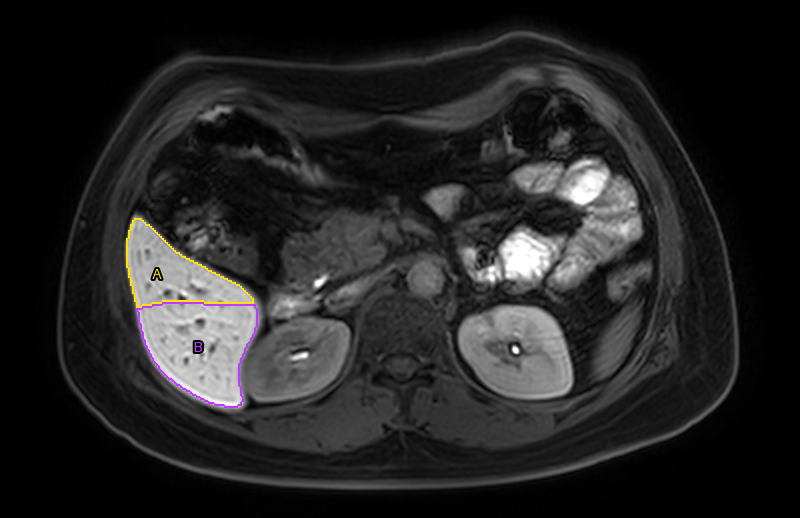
Preoperative liver MRI, hepatobiliary phase (gadoxetate), axial slice, with lettered outlines.
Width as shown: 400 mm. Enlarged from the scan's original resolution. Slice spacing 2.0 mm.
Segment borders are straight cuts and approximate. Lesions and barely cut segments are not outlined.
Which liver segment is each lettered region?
A: segment 5
B: segment 6